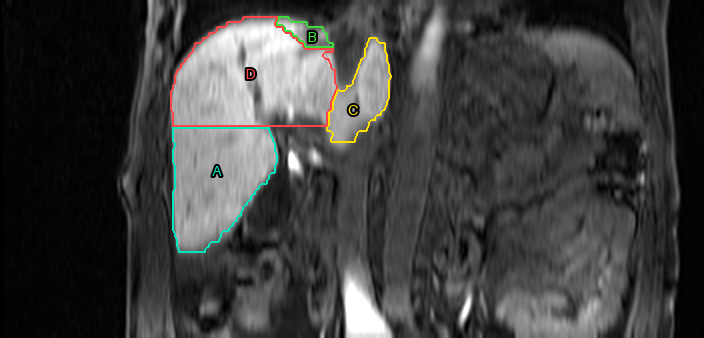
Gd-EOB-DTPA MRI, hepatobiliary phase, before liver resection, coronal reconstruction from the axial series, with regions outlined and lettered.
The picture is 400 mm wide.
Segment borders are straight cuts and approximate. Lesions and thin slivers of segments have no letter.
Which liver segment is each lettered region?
A: S5
B: S7
C: S1
D: S8